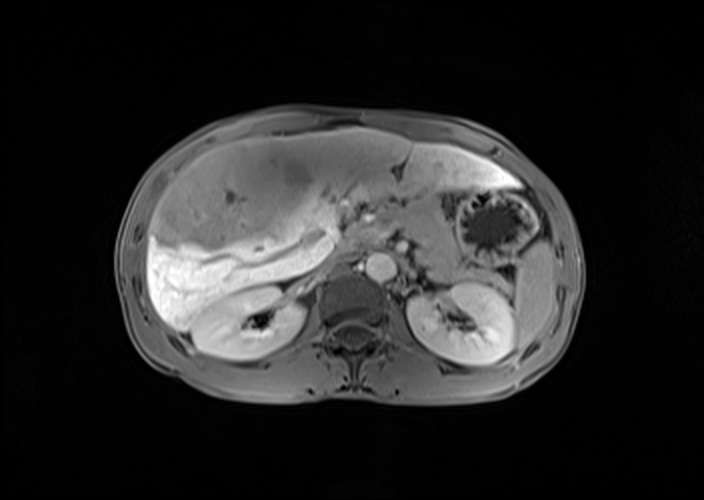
Liver MRI in the hepatobiliary phase after gadoxetic acid, axial image.
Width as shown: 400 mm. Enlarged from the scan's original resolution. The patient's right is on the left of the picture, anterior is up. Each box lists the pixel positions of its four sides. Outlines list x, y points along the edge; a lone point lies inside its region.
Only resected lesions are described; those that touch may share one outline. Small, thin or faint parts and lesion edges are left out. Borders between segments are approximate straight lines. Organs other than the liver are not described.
Segment III is seen at left=400, top=140, right=523, bottom=197. Segment IV: outline (350, 126) (397, 134) (405, 140) (405, 153) (401, 163) (389, 166) (385, 185) (375, 193) (364, 197) (353, 189) (338, 191) (325, 186) (323, 199) (339, 214) (336, 241) (312, 223) (264, 138) (279, 140). Segment V: outline (244, 138) (263, 138) (267, 142) (311, 223) (326, 238) (335, 240) (335, 249) (323, 261) (180, 177) (180, 172) (198, 156) (216, 146). Segment VI is seen at outline (178, 174) (188, 184) (321, 263) (299, 277) (230, 293) (214, 301) (185, 331) (170, 327) (156, 313) (148, 293) (146, 252) (154, 208) (162, 192). The hepatic lesion is seen at left=148, top=140, right=313, bottom=247, located in segments IV, V and VI, longest diameter 99 mm here, hypointense to the surrounding liver.